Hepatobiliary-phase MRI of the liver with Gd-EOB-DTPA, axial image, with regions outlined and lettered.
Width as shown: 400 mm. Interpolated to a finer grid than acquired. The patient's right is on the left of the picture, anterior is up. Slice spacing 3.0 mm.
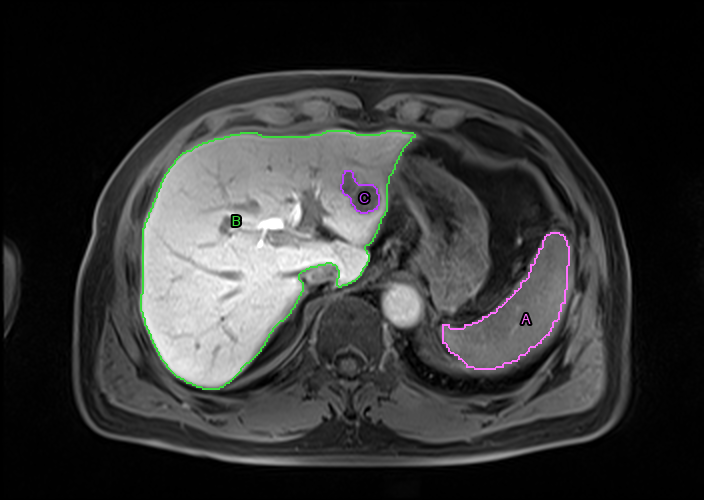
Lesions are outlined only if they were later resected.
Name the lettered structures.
A: spleen
B: liver
C: hepatic lesion (later resected)